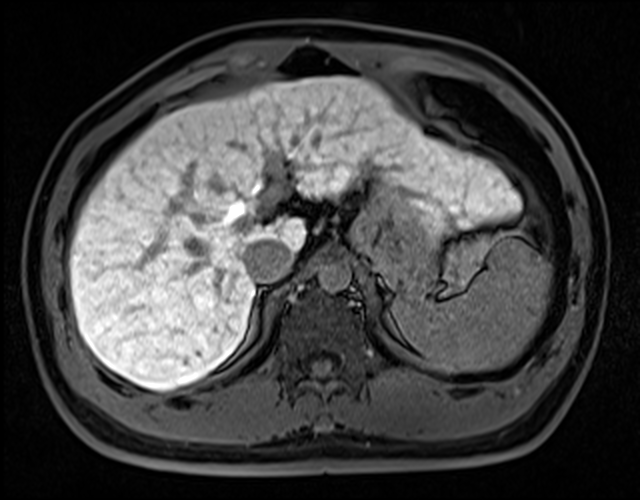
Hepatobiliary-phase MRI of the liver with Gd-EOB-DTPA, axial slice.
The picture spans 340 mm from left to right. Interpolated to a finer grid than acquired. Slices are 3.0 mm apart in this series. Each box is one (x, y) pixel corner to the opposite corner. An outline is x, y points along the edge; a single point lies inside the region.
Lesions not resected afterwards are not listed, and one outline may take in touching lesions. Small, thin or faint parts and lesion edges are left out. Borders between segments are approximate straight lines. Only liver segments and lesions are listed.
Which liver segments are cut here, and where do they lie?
S1 is seen at outline 280,216 297,216 305,222 307,237 299,251 290,251 279,241 252,237 256,226 265,226. S2: outline 326,76 377,86 424,138 489,164 519,207 501,219 432,233 423,265 394,269 380,253 382,236 398,224 426,228 375,165 337,193 298,189 276,84. S4 lies at outline 266,84 275,84 277,88 285,153 265,162 261,185 253,201 246,203 218,179 162,118 192,104 243,94. S7 occupies outline 72,248 199,248 243,252 241,263 253,284 253,297 241,339 227,357 191,381 167,389 154,389 132,381 106,365 80,331 72,295. S8 lies at outline 158,120 163,120 241,202 243,213 237,223 251,232 253,238 243,251 199,247 74,247 78,222 90,194 114,160. The liver lesion occupies outline 398,224 417,224 431,234 433,251 417,269 398,271 380,253 382,236, in S2, measuring 29 mm on this slice, hypointense to the surrounding liver.